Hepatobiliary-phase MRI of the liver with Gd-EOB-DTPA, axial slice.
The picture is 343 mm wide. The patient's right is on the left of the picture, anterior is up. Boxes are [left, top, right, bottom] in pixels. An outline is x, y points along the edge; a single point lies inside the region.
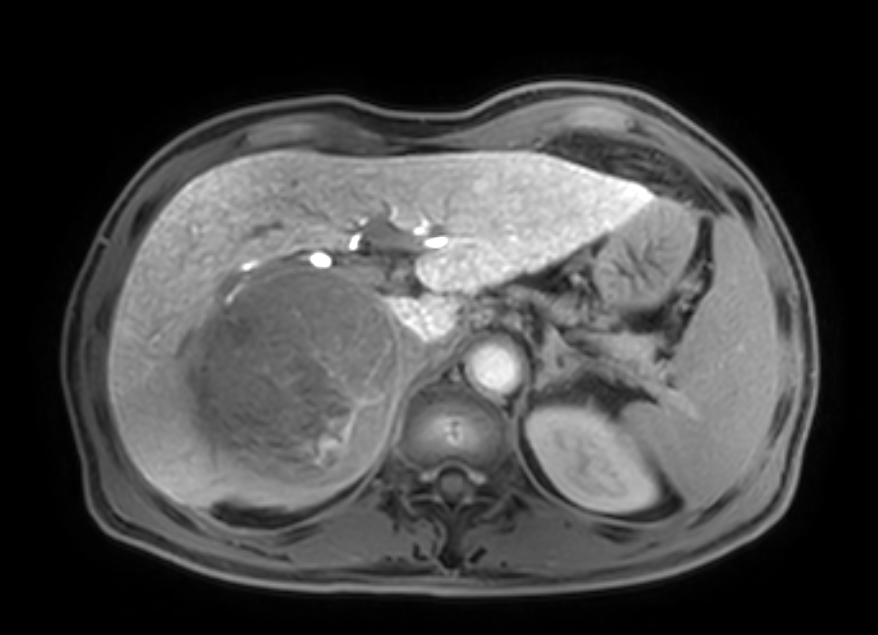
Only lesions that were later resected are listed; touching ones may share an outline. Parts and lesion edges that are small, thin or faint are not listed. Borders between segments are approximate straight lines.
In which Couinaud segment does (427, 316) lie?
Segment I.
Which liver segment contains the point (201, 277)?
Segment V.
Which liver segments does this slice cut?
Segments I, III, IV, V and VI.
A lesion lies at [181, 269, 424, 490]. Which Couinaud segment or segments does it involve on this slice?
Segment VI, partly also segment V.
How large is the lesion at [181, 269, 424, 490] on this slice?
About 96 mm.
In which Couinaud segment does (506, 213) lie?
Segment III.